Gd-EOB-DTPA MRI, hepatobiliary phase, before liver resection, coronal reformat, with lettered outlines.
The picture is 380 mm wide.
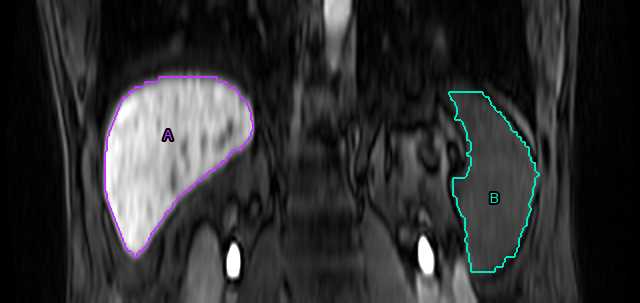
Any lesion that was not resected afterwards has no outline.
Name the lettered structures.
A: liver
B: spleen